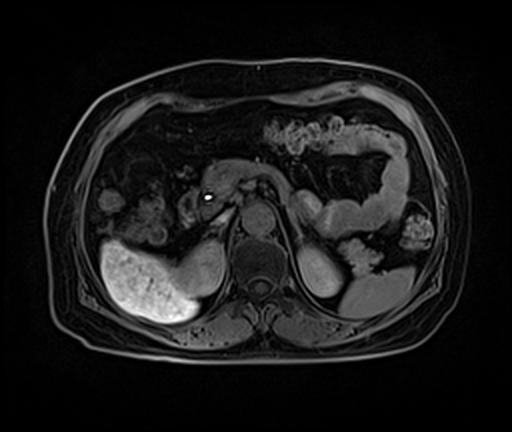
Hepatobiliary-phase MRI of the liver with Gd-EOB-DTPA, axial slice.
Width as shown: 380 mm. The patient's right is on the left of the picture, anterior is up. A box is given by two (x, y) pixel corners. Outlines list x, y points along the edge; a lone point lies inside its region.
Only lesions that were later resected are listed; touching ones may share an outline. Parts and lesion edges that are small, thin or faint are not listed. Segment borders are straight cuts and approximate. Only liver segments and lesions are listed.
Findings:
- Segment V: (116, 260)
- Segment VI: (151, 292)
No resected lesion lies on this slice.